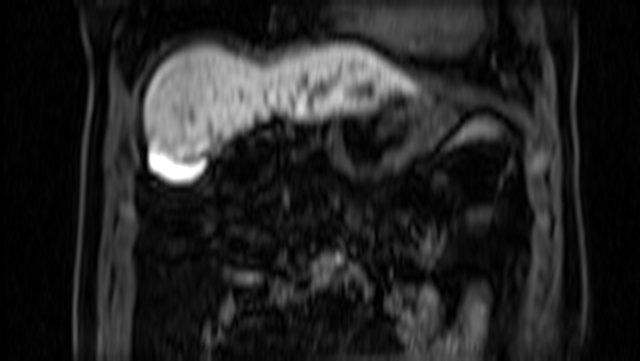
Liver MRI in the hepatobiliary phase after gadoxetic acid, coronal reconstruction from the axial series.
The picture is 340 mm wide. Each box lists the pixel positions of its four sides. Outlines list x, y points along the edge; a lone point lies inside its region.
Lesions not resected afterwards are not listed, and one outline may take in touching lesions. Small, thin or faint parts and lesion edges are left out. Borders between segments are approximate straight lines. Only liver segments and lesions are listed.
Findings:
- Couinaud segment II: outline (315, 45) (364, 45) (371, 56) (382, 56) (391, 68) (408, 73) (425, 94) (395, 95) (392, 101) (371, 106) (368, 112) (355, 112) (353, 117) (290, 117) (318, 88) (320, 57) (314, 54)
- Couinaud segment IV: left=158, top=45, right=319, bottom=151
- Couinaud segment VIII: outline (159, 68) (157, 74) (157, 133) (159, 139) (163, 142) (162, 146) (158, 140) (145, 140) (142, 133) (146, 128) (142, 119) (144, 117) (144, 108) (146, 105) (144, 97) (148, 88) (148, 80) (156, 77)